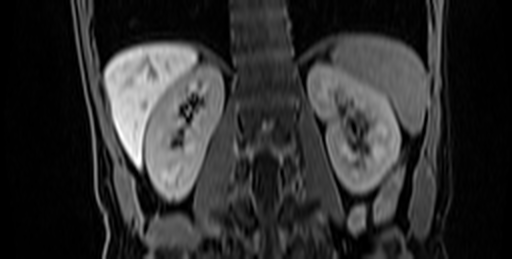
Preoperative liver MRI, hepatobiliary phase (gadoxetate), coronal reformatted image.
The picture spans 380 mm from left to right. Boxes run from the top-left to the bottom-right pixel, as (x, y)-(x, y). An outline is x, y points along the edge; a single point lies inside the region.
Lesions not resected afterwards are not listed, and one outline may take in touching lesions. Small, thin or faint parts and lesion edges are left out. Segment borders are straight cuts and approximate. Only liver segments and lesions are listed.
Couinaud segment VI is seen at (130, 114). Couinaud segment VII lies at (146, 71).
No resected lesion lies on this slice.